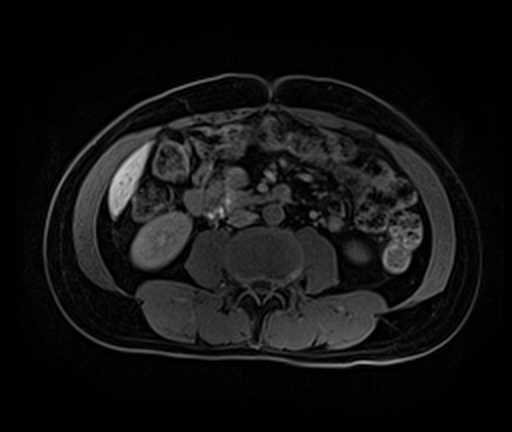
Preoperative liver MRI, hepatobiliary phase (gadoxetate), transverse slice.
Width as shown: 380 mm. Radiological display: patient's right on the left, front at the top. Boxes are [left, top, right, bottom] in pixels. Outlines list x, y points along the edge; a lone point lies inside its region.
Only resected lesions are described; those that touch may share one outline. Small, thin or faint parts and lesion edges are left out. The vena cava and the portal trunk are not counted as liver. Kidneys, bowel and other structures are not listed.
{"liver": "outline 144,146 147,148 147,155 143,167 123,207 114,215 110,209 110,188 114,176 122,167 122,164 134,152", "right paraspinal muscle group (erector spinae)": "[142, 300, 251, 343]", "left paraspinal muscle group (erector spinae)": "[260, 300, 375, 349]"}
No resected lesion lies on this slice.